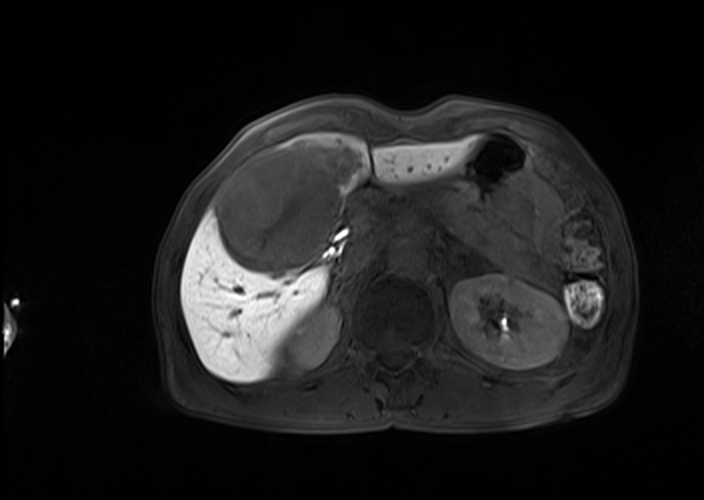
Liver MRI in the hepatobiliary phase after gadoxetic acid, axial slice.
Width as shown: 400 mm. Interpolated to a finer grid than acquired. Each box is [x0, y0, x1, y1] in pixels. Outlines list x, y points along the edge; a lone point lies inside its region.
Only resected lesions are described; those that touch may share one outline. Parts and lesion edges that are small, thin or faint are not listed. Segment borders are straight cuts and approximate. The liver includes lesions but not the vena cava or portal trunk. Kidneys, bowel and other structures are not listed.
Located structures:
- Liver: [182, 134, 369, 381] and [372, 134, 483, 183]
- Right paraspinal muscle group: (338, 396)
- Left paraspinal muscle group: (454, 396)
- Focal liver lesion: [214, 138, 361, 277]; lying in segment V, extending into segment IV; longest diameter 97 mm here; darker than the surrounding parenchyma